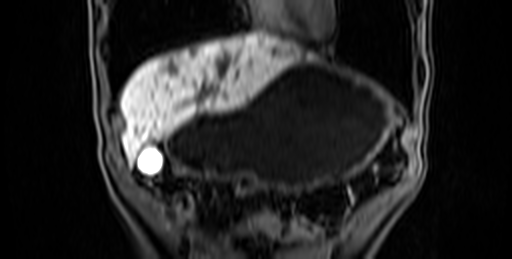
Hepatobiliary-phase MRI of the liver with Gd-EOB-DTPA, coronal reconstruction from the axial series.
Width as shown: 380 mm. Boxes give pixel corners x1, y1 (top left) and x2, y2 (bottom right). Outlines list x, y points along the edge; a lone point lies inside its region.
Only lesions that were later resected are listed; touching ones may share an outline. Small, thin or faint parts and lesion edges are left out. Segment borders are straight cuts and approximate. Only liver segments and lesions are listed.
Couinaud segment II lies at outline 205,36 288,36 290,40 298,40 309,53 319,53 323,59 296,60 294,64 280,68 269,82 272,88 220,88 218,84 209,84 204,88. Couinaud segment III lies at outline 220,89 257,89 257,91 249,102 249,108 233,108 231,112 200,112 204,108 204,97 212,97. Couinaud segment IV: outline 195,40 203,40 203,88 199,90 203,108 185,124 163,128 149,138 143,149 142,90 138,87 142,83 142,65 146,63 146,57 156,57 160,49 178,49 180,45 192,45. Couinaud segment V occupies outline 127,113 141,113 141,148 134,165 128,164 120,140 120,130 128,128 122,120. Couinaud segment VIII occupies outline 138,69 141,69 141,83 137,86 141,90 141,112 125,113 122,112 122,102 118,98 122,95 126,82.
No resected lesion lies on this slice.